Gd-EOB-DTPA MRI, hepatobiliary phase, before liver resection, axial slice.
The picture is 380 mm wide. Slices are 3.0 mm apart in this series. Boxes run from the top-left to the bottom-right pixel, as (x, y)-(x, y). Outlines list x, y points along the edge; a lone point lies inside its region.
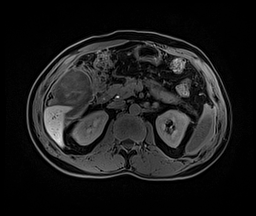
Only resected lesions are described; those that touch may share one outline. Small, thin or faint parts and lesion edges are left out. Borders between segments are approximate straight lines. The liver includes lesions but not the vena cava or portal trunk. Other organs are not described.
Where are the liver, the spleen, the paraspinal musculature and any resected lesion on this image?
The liver lies at outline (71, 69) (81, 69) (88, 75) (92, 86) (92, 94) (89, 104) (86, 107) (85, 110) (79, 116) (75, 117) (73, 120) (63, 127) (63, 146) (62, 147) (48, 133) (44, 124) (43, 111) (46, 107) (49, 106) (48, 102) (52, 97) (52, 85) (54, 84) (63, 72). Spleen: outline (206, 114) (209, 116) (210, 122) (209, 123) (209, 127) (207, 133) (204, 139) (194, 150) (187, 151) (186, 150) (187, 143) (190, 141) (194, 133) (195, 128) (198, 125) (201, 118). The right paraspinal musculature occupies outline (108, 151) (110, 151) (109, 155) (112, 158) (114, 155) (119, 155) (122, 157) (124, 162) (123, 165) (111, 170) (104, 170) (96, 165) (94, 166) (96, 169) (82, 167) (73, 163) (72, 161) (77, 159) (89, 160). The left paraspinal musculature occupies outline (137, 154) (148, 154) (167, 162) (181, 162) (182, 164) (177, 172) (143, 173) (137, 170) (136, 168) (131, 164) (132, 157). The lesion lies at outline (71, 69) (77, 69) (82, 71) (88, 77) (90, 81) (89, 96) (86, 100) (76, 105) (49, 105) (48, 102) (53, 97) (52, 93) (55, 84), located in S5, measuring 73 mm on this slice, hypointense relative to the liver.